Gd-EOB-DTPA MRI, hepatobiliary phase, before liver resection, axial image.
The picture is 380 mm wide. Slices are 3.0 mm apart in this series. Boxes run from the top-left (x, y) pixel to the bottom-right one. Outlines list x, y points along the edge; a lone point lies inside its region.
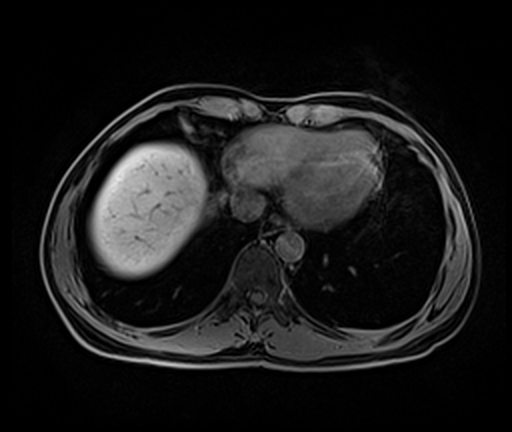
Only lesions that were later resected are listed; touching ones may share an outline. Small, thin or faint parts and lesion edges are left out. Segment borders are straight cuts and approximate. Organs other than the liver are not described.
Segment IV: outline 152,142 181,148 181,153 195,166 201,179 154,147. Segment VII occupies outline 150,232 193,233 187,234 161,269 135,279 116,279 108,275 102,269 88,237 90,234. Segment VIII is seen at outline 150,144 203,182 203,213 199,216 195,231 88,235 96,192 108,166 124,152 147,148.
No resected lesion lies on this slice.